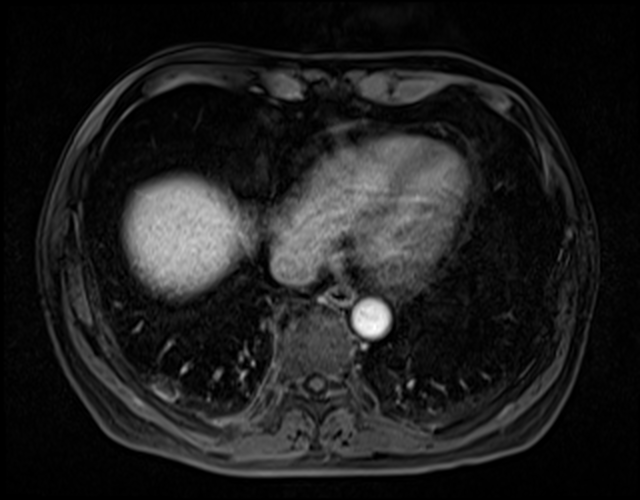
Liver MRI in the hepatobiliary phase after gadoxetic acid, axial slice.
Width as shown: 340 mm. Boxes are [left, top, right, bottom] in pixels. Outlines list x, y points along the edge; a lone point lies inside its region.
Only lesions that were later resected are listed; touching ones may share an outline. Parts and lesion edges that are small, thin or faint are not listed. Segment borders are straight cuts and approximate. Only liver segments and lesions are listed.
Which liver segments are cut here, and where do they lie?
Segment IV: outline 170,176 201,176 221,186 241,216 245,235 226,225 203,205 178,195 156,181. Segment VII is seen at [150, 272, 215, 281]. Segment VIII: outline 152,180 203,206 226,226 245,236 241,249 219,271 146,271 140,265 128,241 126,212 134,192.
No lesion that was later resected is cut by this slice.